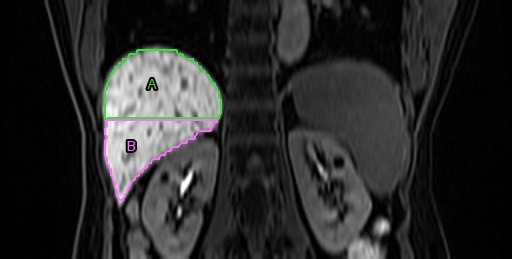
Hepatobiliary-phase MRI of the liver with Gd-EOB-DTPA, coronal reconstruction from the axial series, with regions outlined and lettered.
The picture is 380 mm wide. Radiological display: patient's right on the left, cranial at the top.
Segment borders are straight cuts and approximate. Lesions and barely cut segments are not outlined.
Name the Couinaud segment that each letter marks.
A: segment VII (right posterior section, superior)
B: segment VI (right posterior section, inferior)